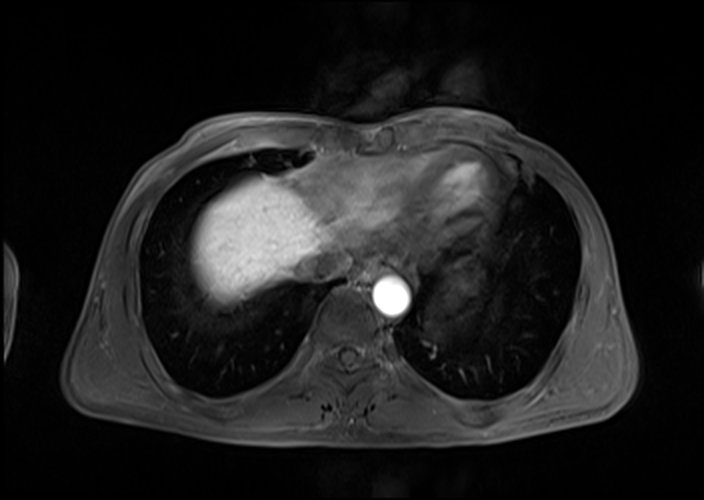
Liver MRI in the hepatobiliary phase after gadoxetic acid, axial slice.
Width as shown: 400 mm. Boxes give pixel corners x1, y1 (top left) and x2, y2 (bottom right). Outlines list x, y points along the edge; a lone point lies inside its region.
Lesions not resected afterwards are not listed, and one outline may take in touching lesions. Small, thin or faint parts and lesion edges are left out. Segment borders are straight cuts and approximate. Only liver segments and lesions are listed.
Segment VII lies at (224, 278). Segment VIII lies at (263, 223).